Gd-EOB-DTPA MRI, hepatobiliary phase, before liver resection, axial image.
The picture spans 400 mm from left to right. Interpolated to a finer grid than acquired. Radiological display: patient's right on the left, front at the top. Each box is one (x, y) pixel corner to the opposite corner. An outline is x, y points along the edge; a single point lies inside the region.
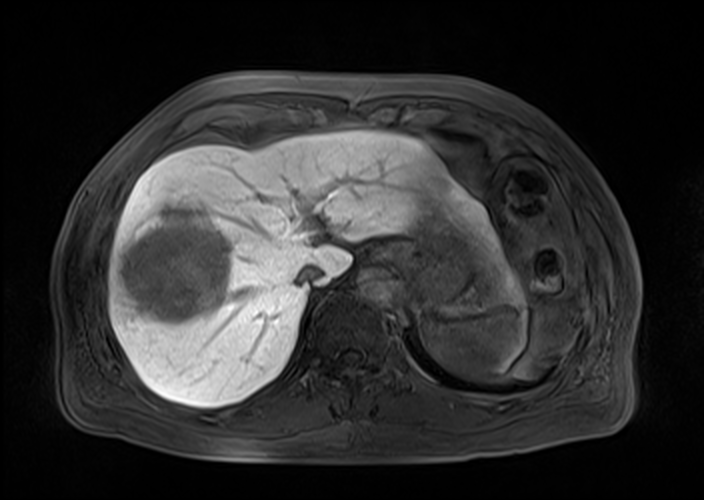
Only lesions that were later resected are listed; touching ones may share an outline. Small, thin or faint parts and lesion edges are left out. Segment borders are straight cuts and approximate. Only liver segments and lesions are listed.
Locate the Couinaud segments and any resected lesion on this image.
Segment I (caudate lobe) lies at (331, 259). Segment III (left lateral section, inferior): (388, 178). Segment IV (left medial section) lies at (272, 189). Segment VII (right posterior section, superior) lies at (218, 353). Segment VIII (right anterior section, superior): (174, 249). The hepatic lesion lies at (118, 208) to (233, 323), lying in segment VIII, measuring 70 mm on this slice, hypointense to the surrounding liver.